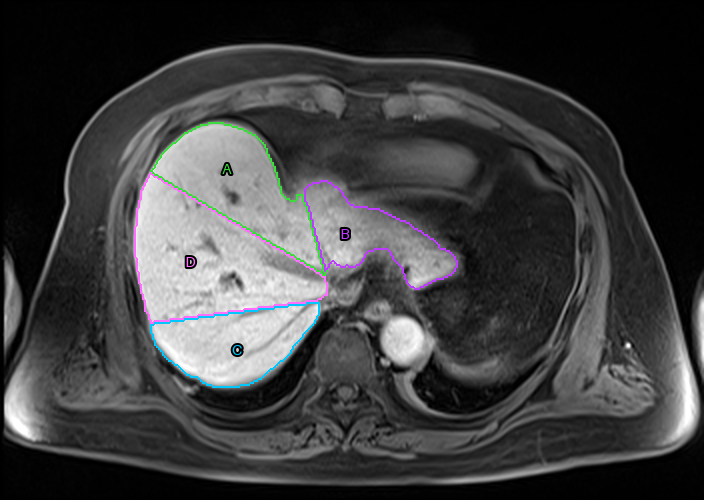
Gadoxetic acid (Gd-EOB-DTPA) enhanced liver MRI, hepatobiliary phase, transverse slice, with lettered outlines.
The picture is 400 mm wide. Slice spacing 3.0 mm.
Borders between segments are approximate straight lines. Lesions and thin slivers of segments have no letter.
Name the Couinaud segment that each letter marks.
A: segment IV (left medial section)
B: segment II (left lateral section, superior)
C: segment VII (right posterior section, superior)
D: segment VIII (right anterior section, superior)